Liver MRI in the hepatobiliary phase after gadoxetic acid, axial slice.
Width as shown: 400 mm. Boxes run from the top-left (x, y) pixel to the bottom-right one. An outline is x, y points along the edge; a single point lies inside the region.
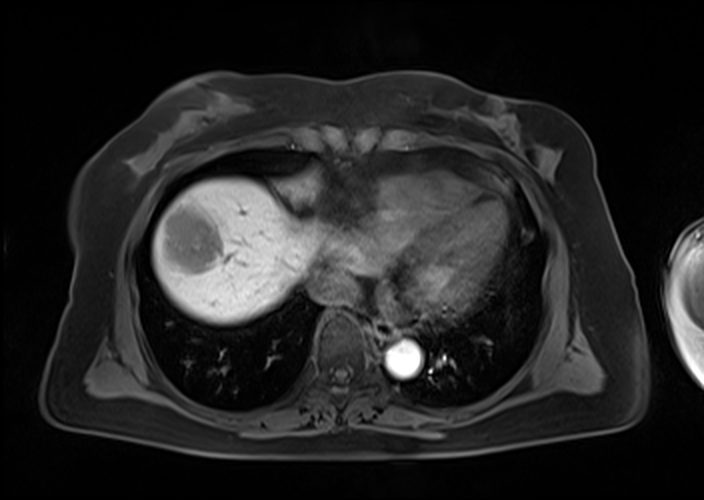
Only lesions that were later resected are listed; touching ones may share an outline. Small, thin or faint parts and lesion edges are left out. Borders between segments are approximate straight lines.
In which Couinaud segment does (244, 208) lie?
Segment IV (left medial section).
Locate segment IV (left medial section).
Outline 210,180 245,180 265,190 289,221 309,236 311,255 305,267 298,269 286,263 178,201 190,188.
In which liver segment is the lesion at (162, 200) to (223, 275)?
Segment VIII.
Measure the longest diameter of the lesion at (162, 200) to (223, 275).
About 43 mm.
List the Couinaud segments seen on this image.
Segments IV and VIII.
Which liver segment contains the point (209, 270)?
Segment VIII (right anterior section, superior).